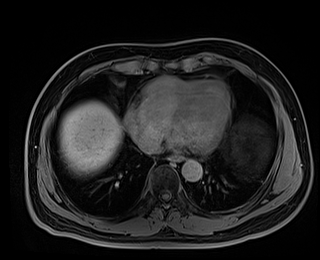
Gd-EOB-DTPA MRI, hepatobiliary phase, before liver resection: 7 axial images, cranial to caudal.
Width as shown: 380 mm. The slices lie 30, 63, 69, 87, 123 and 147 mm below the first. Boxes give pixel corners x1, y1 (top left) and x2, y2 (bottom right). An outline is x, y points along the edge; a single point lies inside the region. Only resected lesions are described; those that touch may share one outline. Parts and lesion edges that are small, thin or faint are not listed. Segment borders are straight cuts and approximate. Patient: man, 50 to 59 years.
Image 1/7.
Seen here: segments IV, VII and VIII.
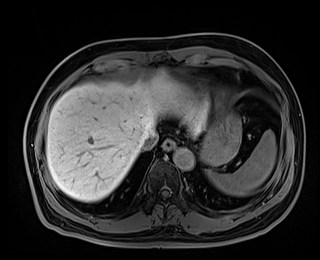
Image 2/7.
Seen here: segments II, IV, VII and VIII.
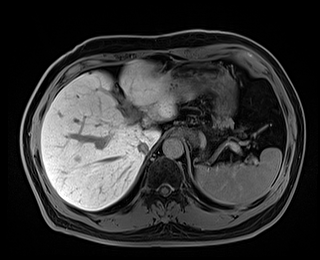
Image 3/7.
Seen here: segments I, III, IV, VII and VIII. Hepatic lesion at x1=74 y1=155 x2=81 y2=162, located in segment VIII, longest diameter 10 mm here, hypointense to the surrounding liver.
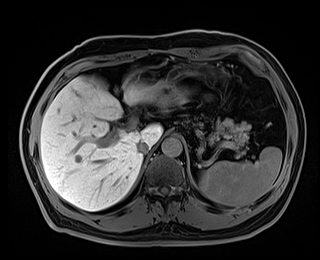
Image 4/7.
Seen here: segments I, III, IV, VII and VIII. Hepatic lesion at x1=74 y1=154 x2=82 y2=163, in segment VIII, measuring 13 mm on this slice, darker than the surrounding parenchyma.
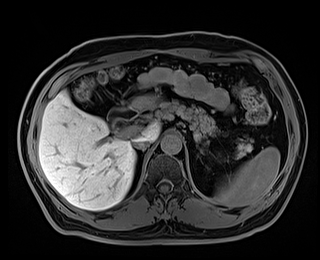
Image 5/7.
Seen here: segments I, V and VI.
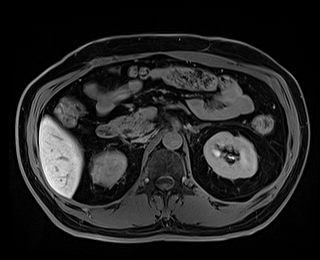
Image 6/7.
Seen here: segments V and VI.
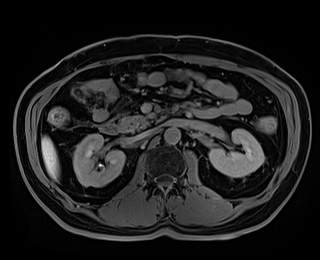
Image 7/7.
Seen here: the liver.
Impression: hepatic lesion in segment VIII, up to 13 mm across; later resected. Histology of the resected specimen: hepatocellular carcinoma. Non-tumoral liver on pathology: fibrosis or cirrhosis.